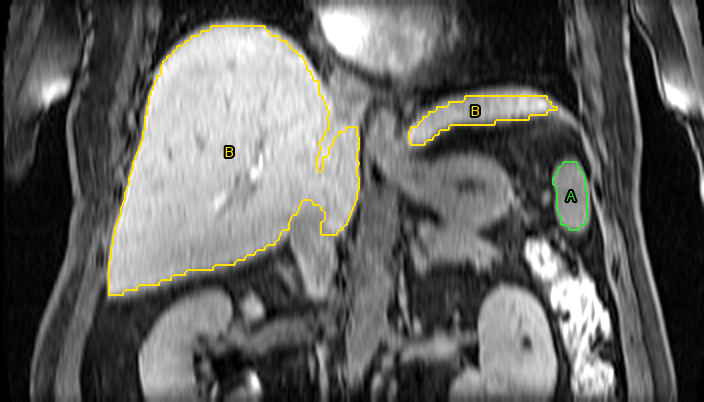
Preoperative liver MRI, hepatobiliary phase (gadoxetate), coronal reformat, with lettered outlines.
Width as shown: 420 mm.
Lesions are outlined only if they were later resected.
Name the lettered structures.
A: spleen
B: liver